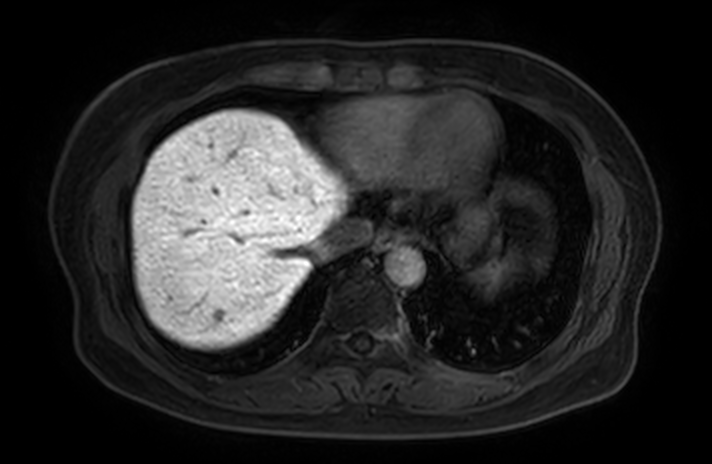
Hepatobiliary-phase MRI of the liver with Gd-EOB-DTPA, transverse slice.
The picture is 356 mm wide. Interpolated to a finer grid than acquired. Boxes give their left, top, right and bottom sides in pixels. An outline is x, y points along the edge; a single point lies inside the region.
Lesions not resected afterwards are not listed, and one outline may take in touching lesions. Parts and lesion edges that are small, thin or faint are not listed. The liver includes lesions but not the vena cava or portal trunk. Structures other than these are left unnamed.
The liver occupies left=132, top=110, right=341, bottom=347.
No lesion that was later resected is cut by this slice.